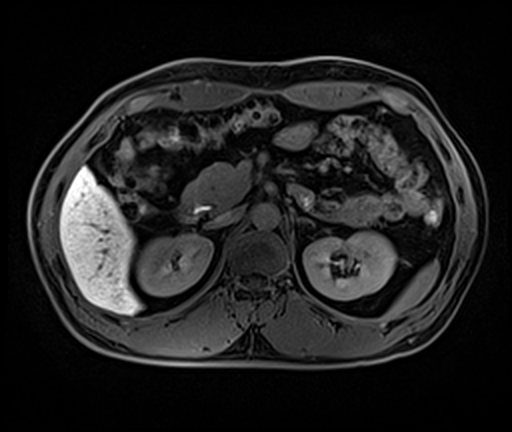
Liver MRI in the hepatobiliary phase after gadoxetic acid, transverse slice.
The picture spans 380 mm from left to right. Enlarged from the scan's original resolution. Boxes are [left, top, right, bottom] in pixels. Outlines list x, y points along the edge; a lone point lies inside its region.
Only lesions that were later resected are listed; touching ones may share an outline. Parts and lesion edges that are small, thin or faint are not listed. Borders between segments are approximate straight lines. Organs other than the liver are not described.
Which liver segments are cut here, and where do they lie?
Segment V lies at (91, 228). Segment VI is seen at (105, 283).
This slice passes through no resected lesion.